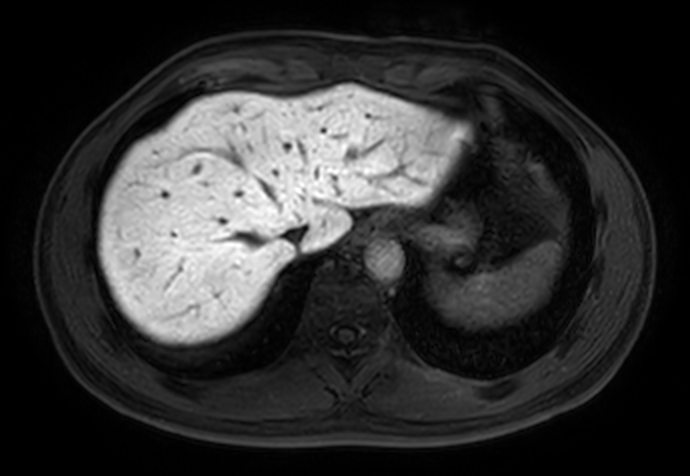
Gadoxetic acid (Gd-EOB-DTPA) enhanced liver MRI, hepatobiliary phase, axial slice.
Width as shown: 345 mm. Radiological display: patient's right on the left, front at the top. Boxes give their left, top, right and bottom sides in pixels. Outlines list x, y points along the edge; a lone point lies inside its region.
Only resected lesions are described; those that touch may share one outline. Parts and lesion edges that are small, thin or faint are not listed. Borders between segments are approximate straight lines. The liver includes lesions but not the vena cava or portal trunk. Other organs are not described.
The liver is seen at left=100, top=84, right=465, bottom=341. The spleen occupies left=444, top=242, right=557, bottom=321.